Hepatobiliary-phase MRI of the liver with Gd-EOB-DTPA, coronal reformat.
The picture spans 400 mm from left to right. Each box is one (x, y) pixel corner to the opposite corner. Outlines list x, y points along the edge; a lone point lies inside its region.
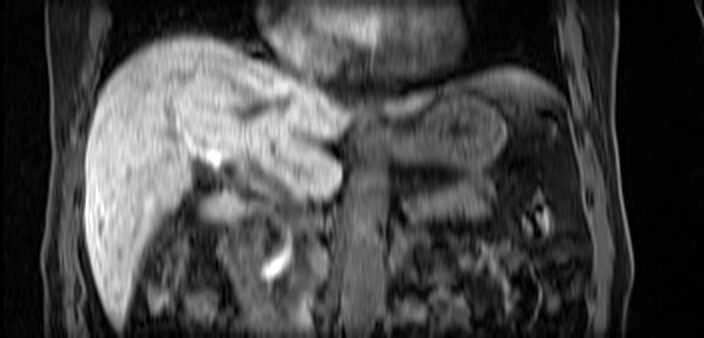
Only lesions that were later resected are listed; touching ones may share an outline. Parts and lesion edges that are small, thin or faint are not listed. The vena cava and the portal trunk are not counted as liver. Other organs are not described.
{"liver": "outline 163,32 224,37 355,114 338,142 303,138 341,165 339,188 306,200 265,173 258,157 173,152 193,170 191,188 155,223 129,315 115,332 98,299 84,236 86,138 110,75 and outline 213,195 236,195 237,199 241,202 241,209 237,212 239,220 238,221 203,221 202,217 204,215 204,207 202,205 199,205 198,202 199,201 210,201 212,199 and point (385, 105)"}